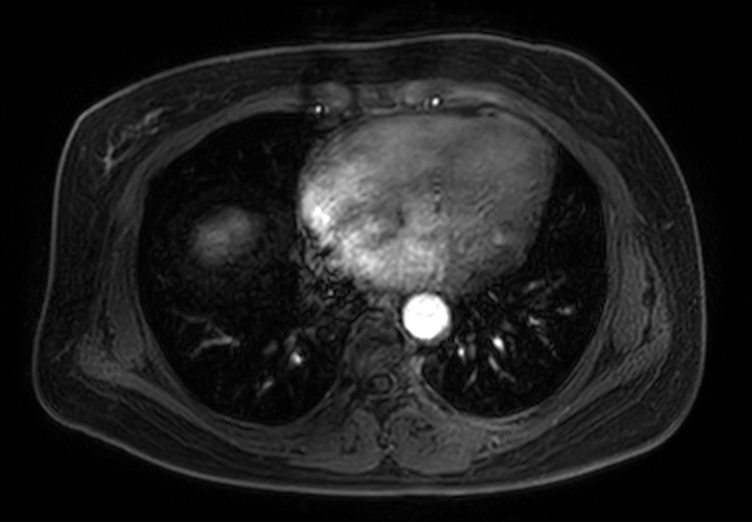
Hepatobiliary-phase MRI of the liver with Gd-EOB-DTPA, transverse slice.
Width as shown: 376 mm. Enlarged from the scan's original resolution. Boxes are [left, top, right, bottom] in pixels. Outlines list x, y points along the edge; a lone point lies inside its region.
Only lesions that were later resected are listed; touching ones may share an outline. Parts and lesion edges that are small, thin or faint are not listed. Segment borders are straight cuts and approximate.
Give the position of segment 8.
(220, 236).
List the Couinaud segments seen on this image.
Segment 8.